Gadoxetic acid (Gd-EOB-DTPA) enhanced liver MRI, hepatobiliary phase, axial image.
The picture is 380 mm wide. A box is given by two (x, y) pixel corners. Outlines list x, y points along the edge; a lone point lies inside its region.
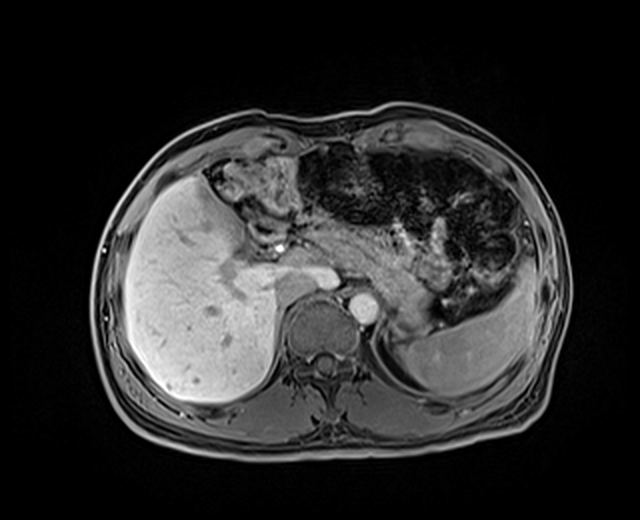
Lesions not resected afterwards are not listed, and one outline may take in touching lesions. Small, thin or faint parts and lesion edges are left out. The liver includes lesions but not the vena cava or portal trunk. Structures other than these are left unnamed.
The liver is seen at outline (186, 178) (195, 178) (205, 193) (219, 204) (239, 238) (235, 242) (235, 251) (240, 258) (254, 264) (277, 264) (287, 270) (273, 286) (275, 339) (271, 369) (257, 387) (237, 399) (221, 403) (190, 403) (172, 397) (136, 357) (126, 333) (124, 292) (130, 248) (158, 194) and outline (312, 266) (331, 266) (331, 269) (339, 278) (339, 283) (333, 289) (324, 289) (316, 283) (316, 280) (311, 275) (304, 275) (302, 273) (304, 268) (311, 268). The spleen lies at outline (526, 262) (531, 262) (537, 272) (535, 319) (527, 339) (495, 373) (469, 389) (444, 393) (408, 371) (398, 353) (400, 346) (453, 332) (485, 318) (512, 293).
No lesion that was later resected is cut by this slice.